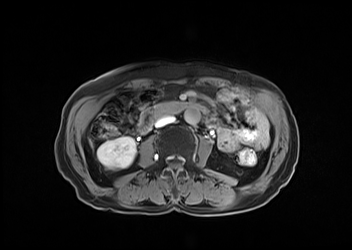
Liver MRI in the hepatobiliary phase after gadoxetic acid, transverse slice.
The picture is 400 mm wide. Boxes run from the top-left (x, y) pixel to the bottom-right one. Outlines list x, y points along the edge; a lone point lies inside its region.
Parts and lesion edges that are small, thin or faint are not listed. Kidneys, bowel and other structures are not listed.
Anatomy and findings:
- Right paraspinal muscle group: outline 158,179 164,180 169,185 169,193 164,195 165,204 158,204 150,198 133,203 125,203 118,196 119,190 125,186 141,186 147,182 148,183 152,180 156,181
- Left paraspinal muscle group: outline 188,180 201,183 207,180 217,187 220,186 217,182 227,184 236,192 236,195 230,203 224,205 211,204 207,198 198,203 187,203 187,197 183,195 180,186